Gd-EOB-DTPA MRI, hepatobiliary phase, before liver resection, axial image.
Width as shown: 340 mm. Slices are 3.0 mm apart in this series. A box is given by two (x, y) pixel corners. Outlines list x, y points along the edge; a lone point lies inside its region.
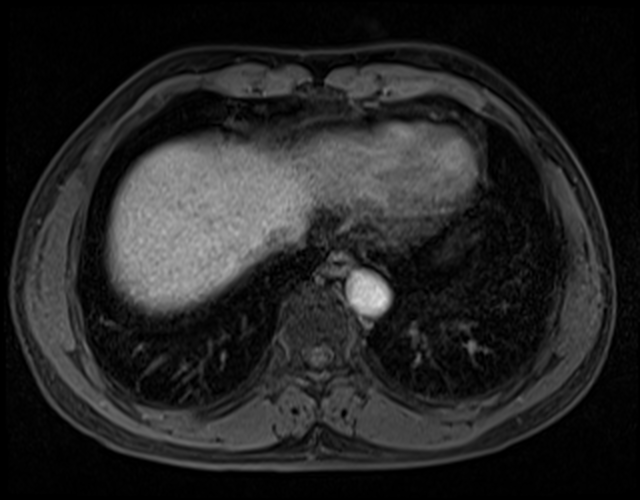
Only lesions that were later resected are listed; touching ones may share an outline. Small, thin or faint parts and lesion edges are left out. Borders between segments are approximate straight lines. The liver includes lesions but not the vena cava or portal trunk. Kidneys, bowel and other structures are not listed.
Anatomy and findings:
- Liver: (110, 142)-(311, 309)
No lesion that was later resected is cut by this slice.